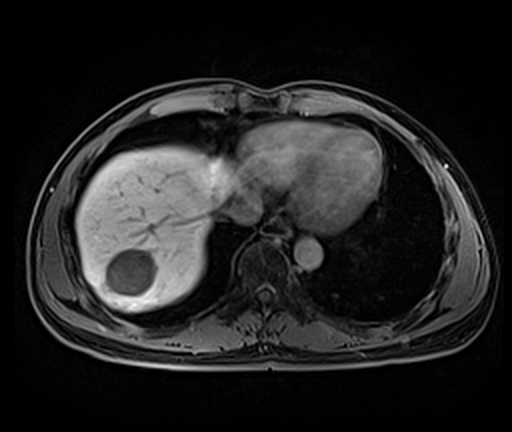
Hepatobiliary-phase MRI of the liver with Gd-EOB-DTPA, transverse slice.
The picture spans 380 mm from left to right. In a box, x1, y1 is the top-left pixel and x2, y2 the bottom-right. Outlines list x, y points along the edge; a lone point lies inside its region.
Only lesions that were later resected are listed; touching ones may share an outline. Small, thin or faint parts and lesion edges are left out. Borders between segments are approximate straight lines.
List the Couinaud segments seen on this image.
Couinaud segments II, IV, VII and VIII.
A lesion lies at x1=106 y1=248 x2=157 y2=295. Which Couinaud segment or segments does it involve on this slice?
Couinaud segment VII.
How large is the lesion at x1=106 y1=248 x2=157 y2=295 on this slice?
About 42 mm.
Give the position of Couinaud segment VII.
Outline 206,224 207,231 203,238 203,269 193,287 169,303 139,311 126,311 106,303 84,275 149,250 162,242 173,240.
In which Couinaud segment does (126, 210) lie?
Couinaud segment VIII.